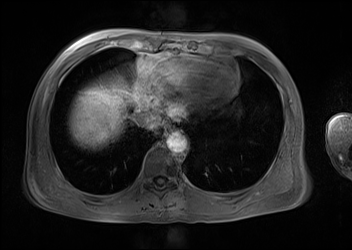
Liver MRI in the hepatobiliary phase after gadoxetic acid, axial slice.
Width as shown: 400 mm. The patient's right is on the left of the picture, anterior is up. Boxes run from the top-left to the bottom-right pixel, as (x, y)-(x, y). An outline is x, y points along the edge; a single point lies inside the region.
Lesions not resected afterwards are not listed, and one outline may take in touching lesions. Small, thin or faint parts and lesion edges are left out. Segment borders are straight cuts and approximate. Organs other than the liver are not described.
{"segment VII (right posterior section, superior)": "outline (80, 91) (118, 108) (124, 109) (122, 113) (121, 127) (113, 135) (112, 140) (106, 145) (98, 148) (91, 148) (77, 143) (72, 137) (69, 126) (69, 112) (71, 110) (74, 97)", "segment VIII (right anterior section, superior)": "outline (94, 84) (104, 84) (118, 89) (126, 101) (126, 106) (123, 109) (81, 90) (74, 96) (86, 86)"}